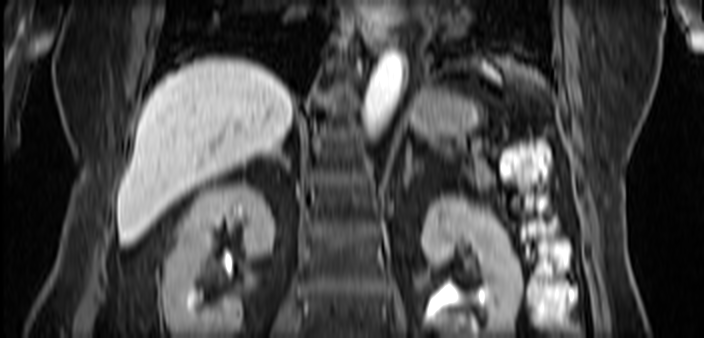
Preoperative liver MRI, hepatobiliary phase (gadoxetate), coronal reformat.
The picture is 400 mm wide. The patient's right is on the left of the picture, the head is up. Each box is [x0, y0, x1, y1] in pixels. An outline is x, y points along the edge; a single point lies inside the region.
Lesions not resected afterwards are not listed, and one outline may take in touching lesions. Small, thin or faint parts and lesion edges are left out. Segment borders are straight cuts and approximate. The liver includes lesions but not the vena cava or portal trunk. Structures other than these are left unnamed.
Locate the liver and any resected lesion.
Liver: [116, 58, 293, 242].